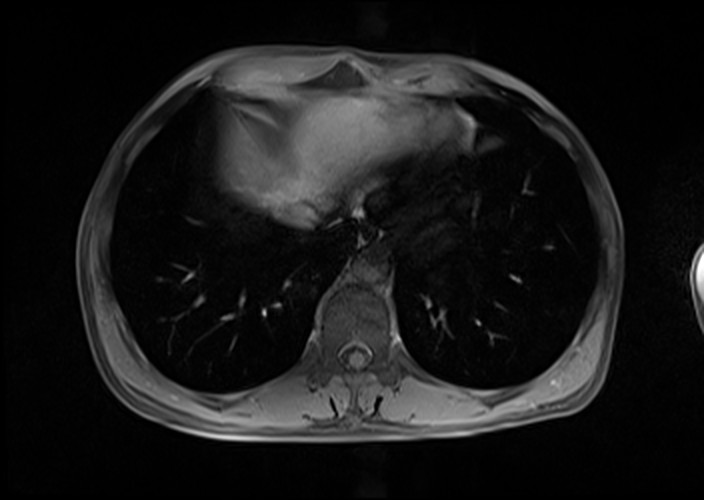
Gd-EOB-DTPA MRI, hepatobiliary phase, before liver resection, axial image.
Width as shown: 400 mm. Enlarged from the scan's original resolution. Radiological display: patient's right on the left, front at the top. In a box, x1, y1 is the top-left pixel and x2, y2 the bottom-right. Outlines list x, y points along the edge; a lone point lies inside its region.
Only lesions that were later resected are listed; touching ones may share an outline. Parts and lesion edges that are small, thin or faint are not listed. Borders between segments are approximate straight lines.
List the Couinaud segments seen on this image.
Couinaud segments II, IV and VIII.
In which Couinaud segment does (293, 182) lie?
Couinaud segment IV.